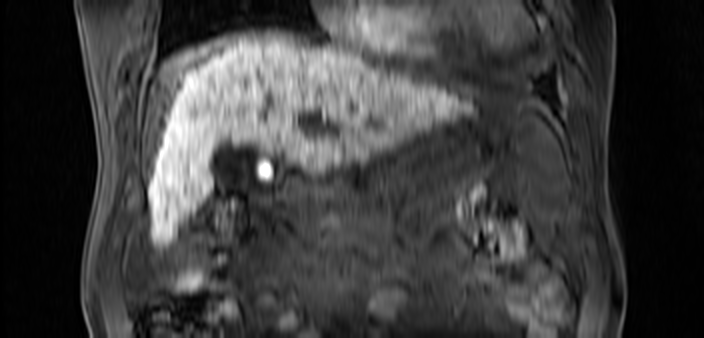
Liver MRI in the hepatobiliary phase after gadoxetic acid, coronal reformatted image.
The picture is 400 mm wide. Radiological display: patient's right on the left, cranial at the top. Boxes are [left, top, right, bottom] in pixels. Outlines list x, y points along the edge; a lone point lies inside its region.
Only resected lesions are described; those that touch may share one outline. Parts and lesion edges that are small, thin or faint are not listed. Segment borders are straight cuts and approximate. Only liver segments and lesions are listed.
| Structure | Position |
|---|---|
| S2 | [310, 48, 475, 126] |
| S3 | [306, 127, 435, 173] |
| S4 | [198, 32, 319, 173] |
| S5 | [148, 148, 215, 247] |
| S8 | outline 205,63 211,64 215,93 199,112 197,125 213,138 213,147 157,147 166,130 164,117 172,96 182,88 190,70 202,69 |
No lesion that was later resected is cut by this slice.